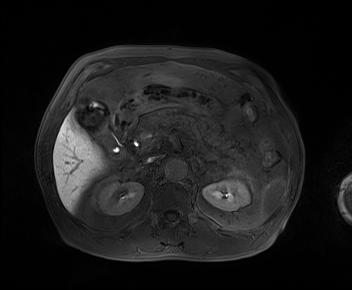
Preoperative liver MRI, hepatobiliary phase (gadoxetate), axial image.
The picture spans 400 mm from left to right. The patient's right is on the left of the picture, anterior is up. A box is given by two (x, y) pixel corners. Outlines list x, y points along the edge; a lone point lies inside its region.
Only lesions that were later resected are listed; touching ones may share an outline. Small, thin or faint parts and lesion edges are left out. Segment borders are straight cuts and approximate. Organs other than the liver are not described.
Couinaud segment V lies at (74, 149). Couinaud segment VI is seen at (70, 183).
This slice passes through no resected lesion.